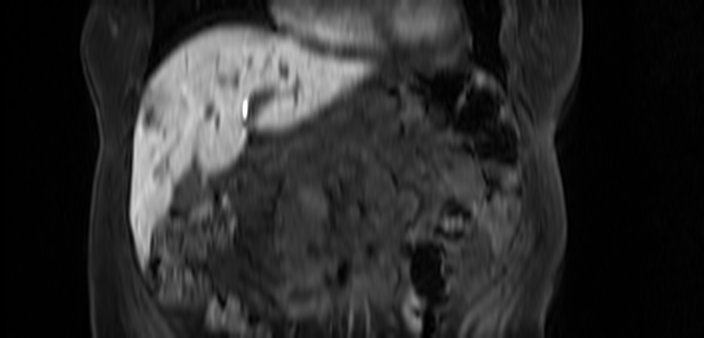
Preoperative liver MRI, hepatobiliary phase (gadoxetate), coronal reconstruction from the axial series.
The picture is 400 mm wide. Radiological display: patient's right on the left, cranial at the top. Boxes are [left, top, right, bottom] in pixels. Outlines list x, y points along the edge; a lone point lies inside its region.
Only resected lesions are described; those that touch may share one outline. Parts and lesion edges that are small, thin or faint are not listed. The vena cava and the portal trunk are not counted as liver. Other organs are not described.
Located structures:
- Liver: outline 221,21 250,21 261,32 298,42 303,53 373,67 335,94 330,105 286,131 260,130 258,117 276,96 255,94 243,107 247,114 241,120 249,130 233,162 220,173 187,168 175,180 141,268 130,220 132,128 138,107 164,59 181,42
- Liver lesion: outline 145,111 156,111 157,112 157,114 153,117 153,120 157,122 157,130 156,131 153,131 152,128 150,126 147,126 146,122 144,120 142,120 142,117; longest diameter 13 mm here; hypointense relative to the liver